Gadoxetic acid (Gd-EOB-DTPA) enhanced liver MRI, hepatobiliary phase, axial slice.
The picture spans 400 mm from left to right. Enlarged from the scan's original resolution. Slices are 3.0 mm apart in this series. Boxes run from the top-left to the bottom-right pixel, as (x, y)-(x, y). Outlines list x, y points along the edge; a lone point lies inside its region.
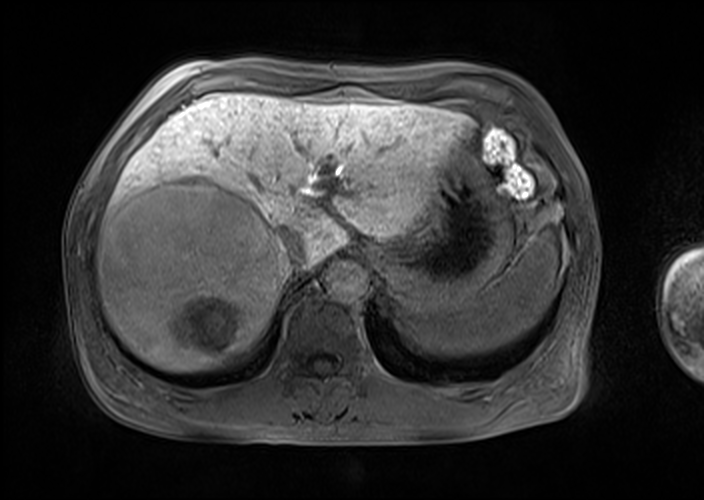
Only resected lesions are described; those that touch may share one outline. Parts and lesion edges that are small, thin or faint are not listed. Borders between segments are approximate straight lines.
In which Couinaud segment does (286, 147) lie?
Segment IV (left medial section).
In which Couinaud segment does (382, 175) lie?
Segment II (left lateral section, superior).
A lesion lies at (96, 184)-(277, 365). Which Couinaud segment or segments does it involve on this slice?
Segment VII.
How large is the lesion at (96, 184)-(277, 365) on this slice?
About 108 mm.
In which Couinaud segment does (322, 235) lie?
Segment I (caudate lobe).
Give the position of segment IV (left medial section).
Outline (222, 96) (279, 98) (286, 102) (313, 102) (341, 108) (319, 207) (306, 209) (295, 223) (284, 225) (204, 111) (204, 102).
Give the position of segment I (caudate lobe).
Outline (310, 208) (323, 208) (349, 230) (347, 243) (313, 267) (304, 263) (302, 238) (294, 229) (298, 218).
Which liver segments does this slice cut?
Segments I, II, IV, VII and VIII.
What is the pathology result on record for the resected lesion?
Hepatocellular carcinoma.